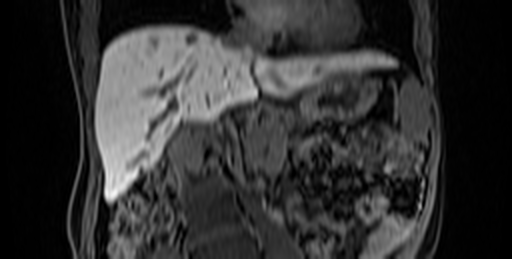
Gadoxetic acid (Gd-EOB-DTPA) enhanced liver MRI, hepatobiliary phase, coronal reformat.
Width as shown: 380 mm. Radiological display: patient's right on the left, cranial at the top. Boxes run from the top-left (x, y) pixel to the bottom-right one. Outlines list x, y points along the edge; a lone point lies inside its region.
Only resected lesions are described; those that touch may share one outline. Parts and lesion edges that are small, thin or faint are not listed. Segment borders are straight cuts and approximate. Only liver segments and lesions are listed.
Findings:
- Segment I (caudate lobe): outline 244,53 249,53 251,57 251,75 257,90 253,99 243,100 241,104 231,104 211,120 198,120 196,116 190,116 206,86 230,61 242,57
- Segment II (left lateral section, superior): outline 242,49 265,49 255,53 263,61 375,49 393,57 395,63 390,68 362,68 360,72 327,72 320,80 290,92 269,92 256,84 252,57
- Segment V (right anterior section, inferior): outline 180,101 195,101 195,104 189,116 181,116 179,118 175,128 171,130 168,136 172,128 172,126 168,124 168,122 172,114 176,112 178,105 180,104
- Segment VI (right posterior section, inferior): (96, 101) to (175, 201)
- Segment VII (right posterior section, superior): outline 143,24 188,24 190,28 206,28 211,33 199,55 189,65 189,75 185,78 181,90 181,100 98,100 102,57 108,45 123,32 131,32 133,28 141,28
- Segment VIII (right anterior section, superior): outline 213,32 219,37 219,43 223,49 241,49 243,55 230,60 205,86 198,100 182,100 182,90 186,78 190,75 190,65 200,55 208,37
- Hepatic lesion: (148, 40) to (155, 48); lying in segment VII; 7 mm across on this slice; darker than the surrounding parenchyma